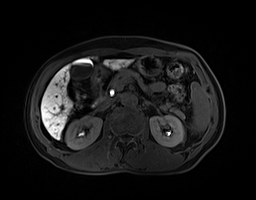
Hepatobiliary-phase MRI of the liver with Gd-EOB-DTPA, transverse slice.
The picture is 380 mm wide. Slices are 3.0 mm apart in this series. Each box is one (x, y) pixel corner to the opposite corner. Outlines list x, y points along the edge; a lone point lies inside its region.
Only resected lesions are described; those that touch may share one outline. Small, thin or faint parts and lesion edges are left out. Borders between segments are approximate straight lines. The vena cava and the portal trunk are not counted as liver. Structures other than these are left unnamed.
Located structures:
- Liver: outline 66,66 68,66 69,78 65,86 65,91 66,96 70,101 71,106 68,110 64,125 59,135 59,138 57,139 50,134 43,122 41,113 41,104 44,93 51,80 62,68 and outline 107,59 109,60 112,59 126,59 127,60 131,60 131,61 127,65 114,69 104,63 104,61
- Spleen: outline 194,82 200,86 207,100 208,105 206,125 202,130 199,130 197,128 194,121 195,113 192,96 192,85
- Right paraspinal muscle group: outline 103,146 109,147 112,156 113,151 117,146 120,147 122,149 122,158 115,165 100,169 78,167 73,165 67,159 67,156 90,154
- Left paraspinal muscle group: outline 147,145 150,145 161,151 179,154 182,160 177,165 171,168 146,168 143,166 131,165 128,162 129,150 132,148 138,148 138,151 142,153
This slice passes through no resected lesion.